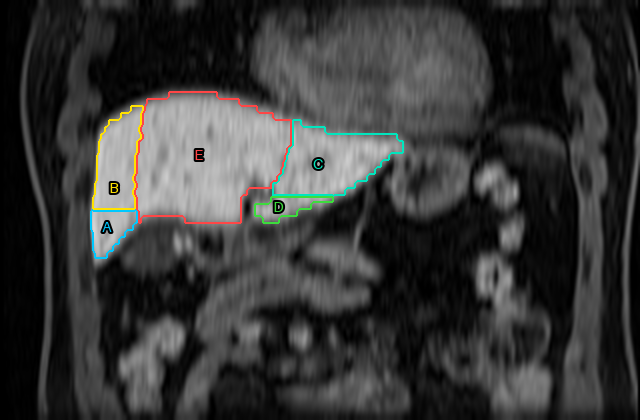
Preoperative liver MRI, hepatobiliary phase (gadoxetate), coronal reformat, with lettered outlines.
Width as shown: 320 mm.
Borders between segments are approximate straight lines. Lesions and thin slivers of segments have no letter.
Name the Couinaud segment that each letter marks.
A: segment V
B: segment VIII
C: segment II
D: segment III
E: segment IV